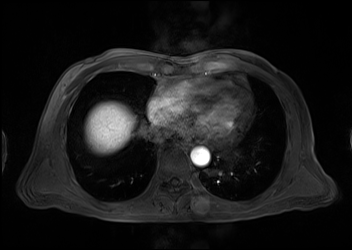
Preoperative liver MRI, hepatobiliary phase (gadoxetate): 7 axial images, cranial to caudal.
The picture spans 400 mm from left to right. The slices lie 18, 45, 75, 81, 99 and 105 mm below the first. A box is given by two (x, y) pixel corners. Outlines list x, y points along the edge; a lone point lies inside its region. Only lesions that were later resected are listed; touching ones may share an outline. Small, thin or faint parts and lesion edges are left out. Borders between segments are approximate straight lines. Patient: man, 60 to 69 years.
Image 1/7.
Seen here: segments IV, VII and VIII.
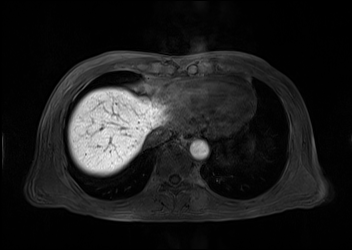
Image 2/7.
Seen here: segments II, IV, VII and VIII.
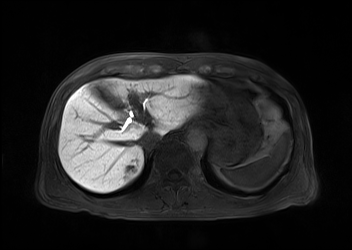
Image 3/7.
Seen here: segments I, II, IV, VII and VIII.
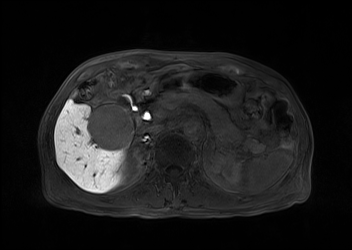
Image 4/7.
Seen here: segments V and VI. Focal liver lesion at (87, 103)-(134, 150), located in segment V with extension into segment VI, 56 mm across on this slice, hypointense to the surrounding liver.
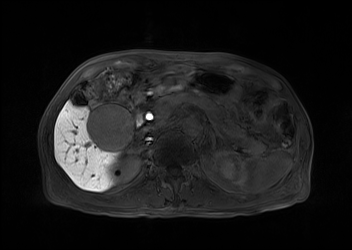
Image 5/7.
Seen here: segments V and VI. Focal liver lesion at (86, 104)-(134, 153), in segment V with extension into segment VI, longest diameter 60 mm here, hypointense relative to the liver.
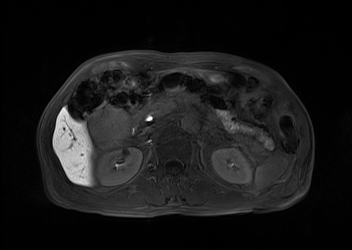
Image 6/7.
Seen here: segments V and VI. Focal liver lesion at (91, 106)-(129, 146), located in segment V, 48 mm across on this slice, hypointense relative to the liver.
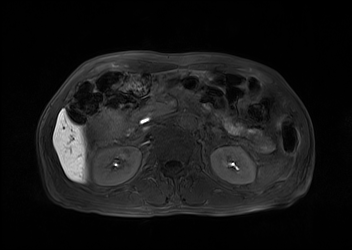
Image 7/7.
Seen here: segments V and VI. Focal liver lesion at (92, 111)-(126, 142), in segment V, measuring 42 mm on this slice.
Summary: focal liver lesion in segment V, partly also segment VI, up to 60 mm across; later resected. Pathology after resection: hepatocellular carcinoma.